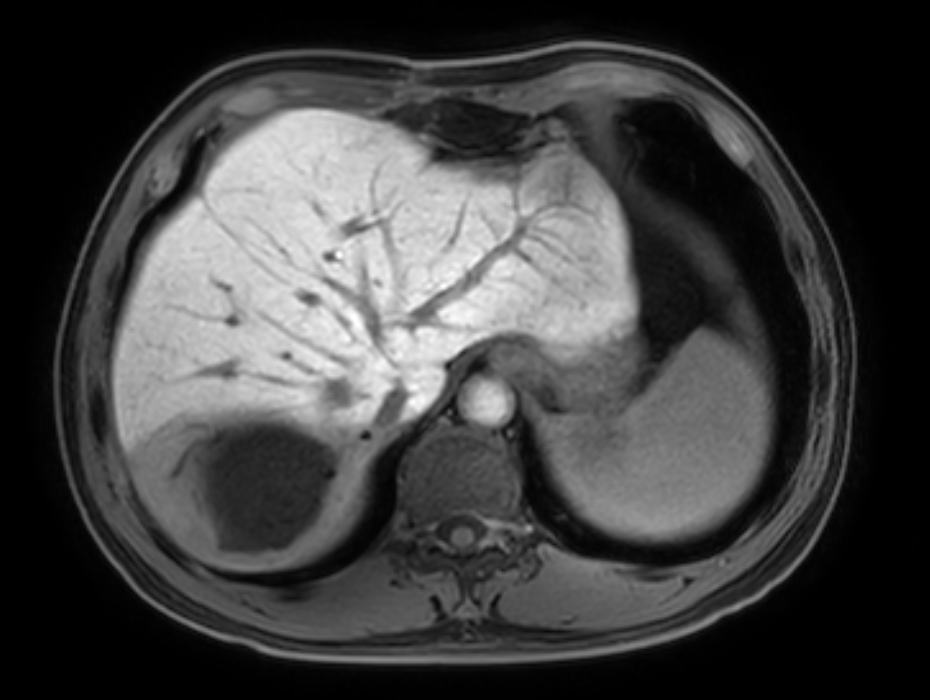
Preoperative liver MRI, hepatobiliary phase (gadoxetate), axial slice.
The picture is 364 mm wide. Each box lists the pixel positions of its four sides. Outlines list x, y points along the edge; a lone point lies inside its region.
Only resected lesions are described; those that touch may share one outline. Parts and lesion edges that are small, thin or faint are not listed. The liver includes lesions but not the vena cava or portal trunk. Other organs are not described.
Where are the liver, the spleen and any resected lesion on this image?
The liver lies at outline (300, 109) (357, 117) (442, 166) (514, 171) (552, 151) (579, 156) (619, 197) (635, 319) (578, 360) (544, 338) (482, 336) (439, 364) (449, 379) (436, 404) (404, 421) (410, 392) (398, 382) (370, 422) (375, 443) (343, 536) (297, 567) (214, 566) (171, 540) (127, 458) (111, 395) (117, 327) (146, 246) (192, 207) (214, 160) (247, 129). Spleen: outline (704, 330) (719, 335) (741, 354) (760, 388) (763, 463) (757, 478) (716, 516) (677, 532) (635, 534) (590, 516) (565, 489) (550, 462) (550, 432) (615, 424) (627, 408) (655, 388) (666, 366). The focal liver lesion is seen at outline (245, 421) (282, 421) (317, 435) (331, 449) (335, 472) (329, 481) (326, 512) (298, 543) (258, 554) (219, 555) (202, 503) (203, 463) (218, 432), 61 mm across on this slice, hypointense relative to the liver.